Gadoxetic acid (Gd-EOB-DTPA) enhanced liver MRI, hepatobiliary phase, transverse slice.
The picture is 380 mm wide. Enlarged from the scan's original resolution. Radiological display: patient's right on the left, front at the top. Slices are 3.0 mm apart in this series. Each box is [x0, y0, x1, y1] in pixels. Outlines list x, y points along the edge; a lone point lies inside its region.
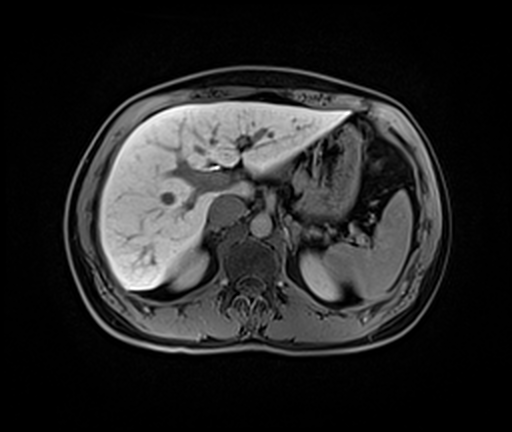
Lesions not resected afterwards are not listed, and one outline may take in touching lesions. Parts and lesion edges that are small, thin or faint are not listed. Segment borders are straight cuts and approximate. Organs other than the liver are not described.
Segment I lies at [230, 182, 251, 197]. Segment III occupies [244, 102, 349, 171]. Segment IV occupies outline 216,102 247,102 247,133 235,140 239,159 233,165 222,165 214,161 210,150 178,109 188,104. Segment V lies at outline 172,108 179,110 187,125 203,142 213,158 213,161 208,161 201,169 192,167 187,161 177,164 175,175 191,186 191,197 186,201 106,185 116,158 130,134 152,116. Segment VI occupies [100, 186, 209, 289].
This slice passes through no resected lesion.